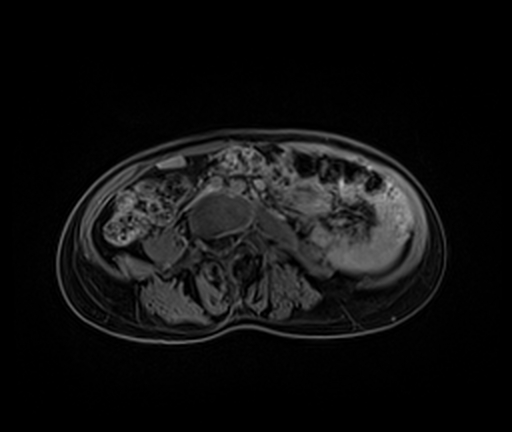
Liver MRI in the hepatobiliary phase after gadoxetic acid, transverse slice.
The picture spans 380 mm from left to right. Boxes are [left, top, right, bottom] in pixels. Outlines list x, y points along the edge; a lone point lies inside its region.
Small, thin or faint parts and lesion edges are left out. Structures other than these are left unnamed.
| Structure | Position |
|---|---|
| right paraspinal muscle group (erector spinae) | [140, 272, 227, 325] |
| left paraspinal muscle group (erector spinae) | [246, 264, 321, 319] |